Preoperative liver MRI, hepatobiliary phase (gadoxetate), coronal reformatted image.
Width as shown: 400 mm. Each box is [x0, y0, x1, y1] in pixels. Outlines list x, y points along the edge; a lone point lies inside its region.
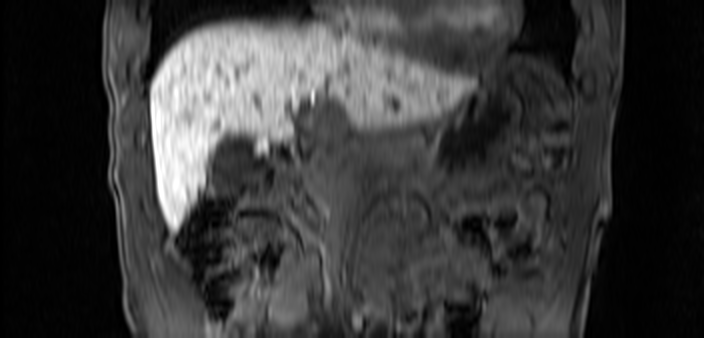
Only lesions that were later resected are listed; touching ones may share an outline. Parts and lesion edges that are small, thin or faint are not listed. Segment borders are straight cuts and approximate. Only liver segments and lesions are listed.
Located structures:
- Segment II: outline 343,37 362,37 365,48 387,48 401,58 426,58 443,74 474,79 477,88 445,115 314,115 326,85 340,72 336,64 344,56 338,51 346,46
- Segment III: outline 313,116 446,116 447,120 419,120 416,126 393,126 390,131 347,131 340,142 317,142 306,125
- Segment IV: outline 239,21 290,21 343,33 345,46 337,48 343,56 335,64 339,72 325,85 311,120 299,120 286,142 236,136 228,120 240,109 230,101 248,83 250,64 258,61
- Segment V: outline 150,132 235,133 209,154 205,194 193,202 189,215 183,217 179,236 173,241 168,236 156,194
- Segment VIII: outline 215,21 236,21 242,26 249,38 245,46 257,59 249,64 247,83 229,101 239,107 227,117 233,131 150,131 148,96 154,70 179,37 195,26 213,26
- Lesion: [310, 95, 351, 142]; lying in segment III with extension into segment II; measuring 29 mm on this slice; hypointense relative to the liver